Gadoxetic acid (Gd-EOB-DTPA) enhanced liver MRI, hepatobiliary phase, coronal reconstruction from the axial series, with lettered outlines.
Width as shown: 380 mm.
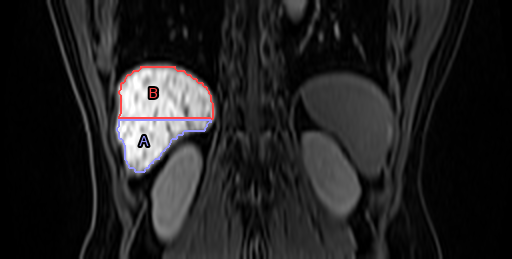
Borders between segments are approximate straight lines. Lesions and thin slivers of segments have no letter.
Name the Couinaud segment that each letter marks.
A: segment VI (right posterior section, inferior)
B: segment VII (right posterior section, superior)